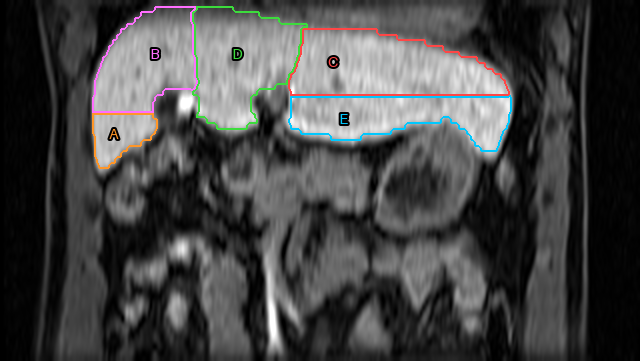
Hepatobiliary-phase MRI of the liver with Gd-EOB-DTPA, coronal reconstruction from the axial series, with lettered outlines.
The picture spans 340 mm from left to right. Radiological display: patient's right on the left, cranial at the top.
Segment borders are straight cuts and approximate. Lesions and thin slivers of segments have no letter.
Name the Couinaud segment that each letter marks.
A: segment V
B: segment VIII
C: segment II
D: segment IV
E: segment III